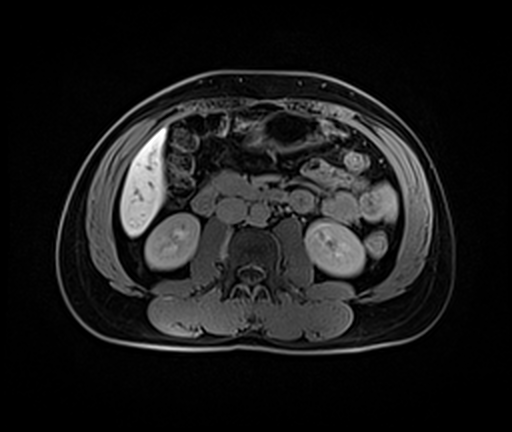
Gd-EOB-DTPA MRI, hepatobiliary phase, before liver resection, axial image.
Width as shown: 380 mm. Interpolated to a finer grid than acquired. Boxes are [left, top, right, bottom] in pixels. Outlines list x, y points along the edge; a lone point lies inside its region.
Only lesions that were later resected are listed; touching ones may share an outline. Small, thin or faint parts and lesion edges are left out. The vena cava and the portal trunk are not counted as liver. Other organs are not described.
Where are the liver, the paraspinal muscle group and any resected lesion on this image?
The liver lies at [120, 130, 163, 235]. The right paraspinal muscle group lies at [148, 286, 247, 335]. The left paraspinal muscle group occupies [258, 292, 353, 339].
No resected lesion lies on this slice.